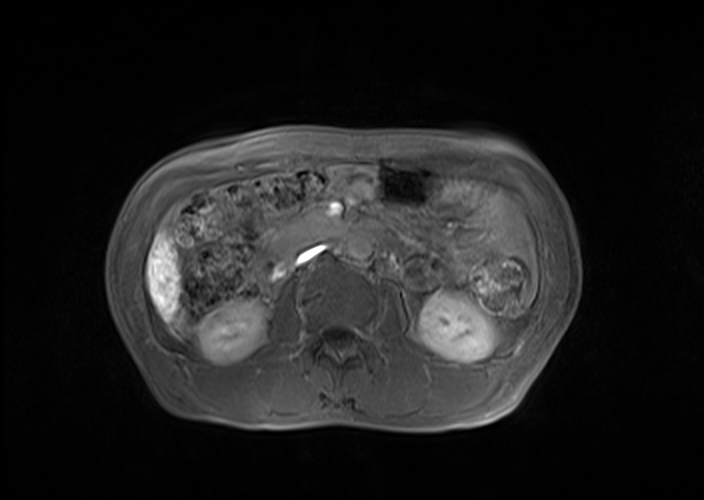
Gd-EOB-DTPA MRI, hepatobiliary phase, before liver resection, axial image.
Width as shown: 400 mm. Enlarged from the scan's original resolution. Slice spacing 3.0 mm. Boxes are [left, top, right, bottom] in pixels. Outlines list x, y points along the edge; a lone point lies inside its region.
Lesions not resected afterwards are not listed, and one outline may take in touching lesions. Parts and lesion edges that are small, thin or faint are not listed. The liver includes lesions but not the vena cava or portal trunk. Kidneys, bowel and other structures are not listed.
Anatomy and findings:
- Liver: [146, 232, 179, 321]
- Right paraspinal muscle group: (282, 386)
- Left paraspinal muscle group: [348, 356, 493, 417]
This slice passes through no resected lesion.